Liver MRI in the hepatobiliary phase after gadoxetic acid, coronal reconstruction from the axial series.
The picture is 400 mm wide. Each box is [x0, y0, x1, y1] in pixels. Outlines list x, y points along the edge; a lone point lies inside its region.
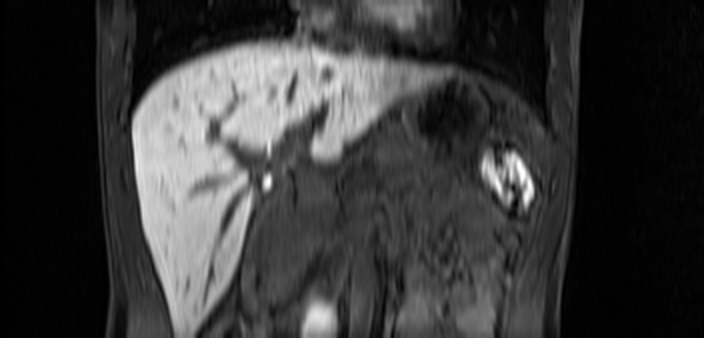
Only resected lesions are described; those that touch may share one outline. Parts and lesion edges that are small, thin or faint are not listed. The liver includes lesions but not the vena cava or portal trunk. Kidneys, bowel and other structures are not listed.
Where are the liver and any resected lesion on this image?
The liver lies at outline 221,42 308,42 335,53 378,53 393,63 452,63 457,74 467,77 393,99 360,142 343,143 340,163 313,163 306,147 277,147 253,170 255,183 247,186 251,204 241,257 227,289 197,328 197,337 172,337 174,318 140,215 130,122 153,79 173,63.
This slice passes through no resected lesion.